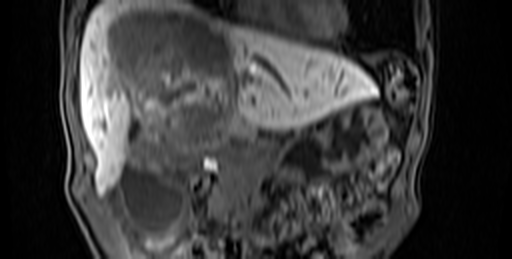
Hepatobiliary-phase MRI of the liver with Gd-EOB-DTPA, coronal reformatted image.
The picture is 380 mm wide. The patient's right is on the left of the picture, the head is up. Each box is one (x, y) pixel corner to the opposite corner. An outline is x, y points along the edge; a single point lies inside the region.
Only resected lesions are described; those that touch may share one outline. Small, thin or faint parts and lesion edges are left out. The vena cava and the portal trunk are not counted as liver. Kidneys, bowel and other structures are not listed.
{"liver": "(78, 0) to (379, 197)", "lesion": "(108, 8) to (233, 173); longest diameter 130 mm here; darker than the surrounding parenchyma"}